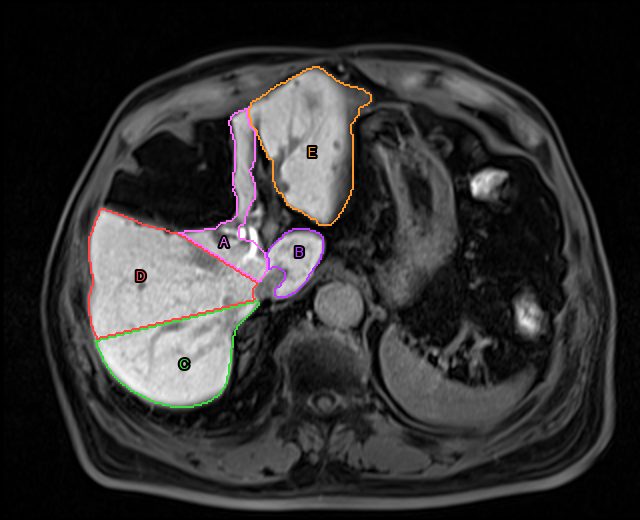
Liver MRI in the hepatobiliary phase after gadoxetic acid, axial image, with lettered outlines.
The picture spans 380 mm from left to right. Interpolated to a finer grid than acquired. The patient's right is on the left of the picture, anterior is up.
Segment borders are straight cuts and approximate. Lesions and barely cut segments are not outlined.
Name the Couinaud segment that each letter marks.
A: segment IV (left medial section)
B: segment I (caudate lobe)
C: segment VII (right posterior section, superior)
D: segment VIII (right anterior section, superior)
E: segment III (left lateral section, inferior)